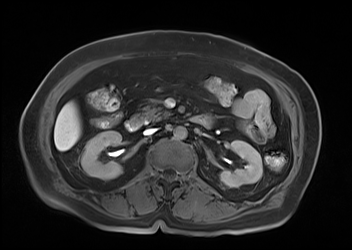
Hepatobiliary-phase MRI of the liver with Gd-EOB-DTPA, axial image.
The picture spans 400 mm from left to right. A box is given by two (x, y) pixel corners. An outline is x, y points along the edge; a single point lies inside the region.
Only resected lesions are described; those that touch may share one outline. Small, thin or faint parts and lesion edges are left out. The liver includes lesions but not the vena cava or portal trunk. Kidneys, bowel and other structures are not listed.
{"liver": "(54, 98)-(81, 151)", "right paraspinal musculature": "(101, 182)-(162, 215)", "left paraspinal musculature": "(172, 187)-(235, 221)"}